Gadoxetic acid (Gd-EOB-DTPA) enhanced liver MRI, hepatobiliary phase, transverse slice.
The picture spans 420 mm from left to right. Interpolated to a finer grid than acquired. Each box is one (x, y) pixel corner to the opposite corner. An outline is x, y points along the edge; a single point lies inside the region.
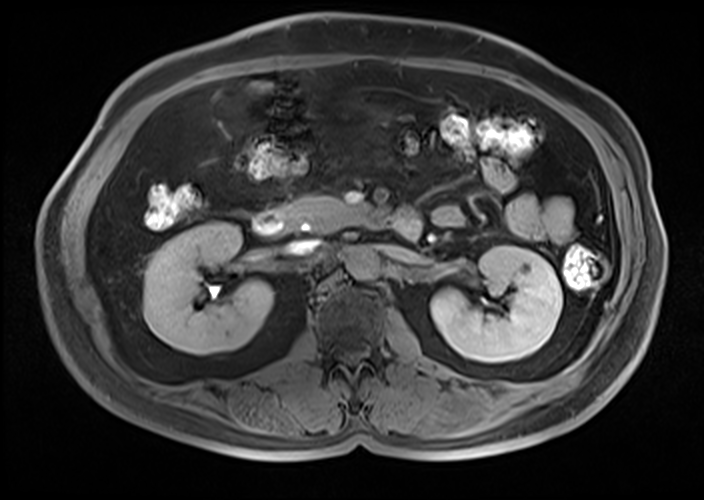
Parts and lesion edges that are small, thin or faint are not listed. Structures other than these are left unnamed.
The right paraspinal muscle group (erector spinae) is seen at outline 312,370 321,374 324,384 331,380 341,382 347,388 347,397 339,404 341,421 333,431 304,431 299,435 270,433 263,429 244,429 228,415 226,398 236,390 269,390 290,376. The left paraspinal muscle group (erector spinae) is seen at outline 392,366 435,380 444,390 452,386 485,390 493,398 493,417 473,431 449,437 420,437 413,433 378,429 372,423 372,408 362,397 362,386 370,378 383,382.